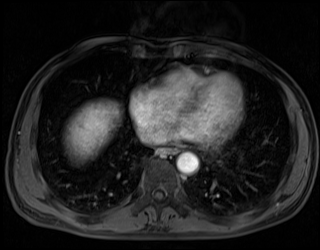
Liver MRI in the hepatobiliary phase after gadoxetic acid, axial image.
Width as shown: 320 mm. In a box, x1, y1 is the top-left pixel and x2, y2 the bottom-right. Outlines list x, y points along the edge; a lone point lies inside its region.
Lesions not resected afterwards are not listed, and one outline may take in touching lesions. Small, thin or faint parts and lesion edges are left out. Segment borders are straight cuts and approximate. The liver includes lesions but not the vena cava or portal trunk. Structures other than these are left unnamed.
{"liver": "outline 100,99 114,101 120,110 120,116 115,124 115,132 104,147 95,149 84,156 70,156 64,144 64,127 68,118 86,102"}
No lesion that was later resected is cut by this slice.